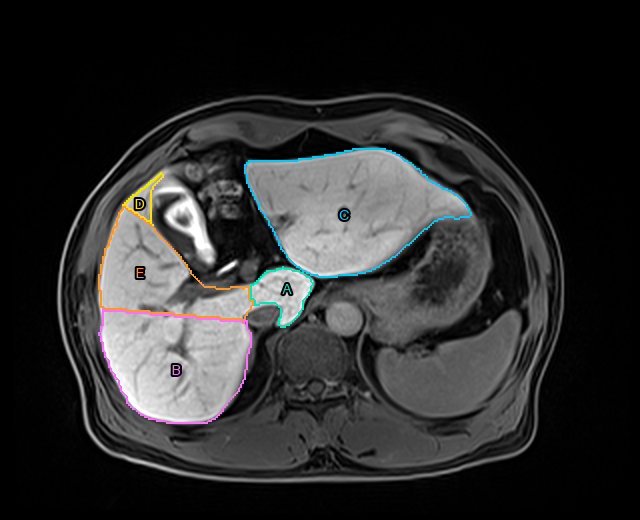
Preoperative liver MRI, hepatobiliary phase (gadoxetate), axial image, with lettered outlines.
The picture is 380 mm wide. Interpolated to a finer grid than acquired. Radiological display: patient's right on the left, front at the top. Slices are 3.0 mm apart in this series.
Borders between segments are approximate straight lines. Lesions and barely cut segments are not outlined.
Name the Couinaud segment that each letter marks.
A: segment 1
B: segment 6
C: segment 3
D: segment 4
E: segment 5